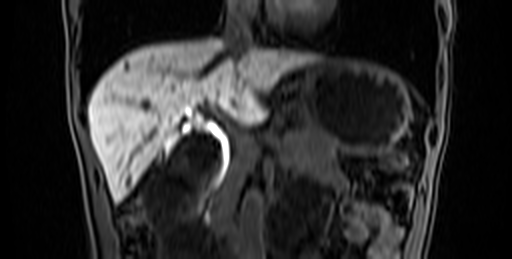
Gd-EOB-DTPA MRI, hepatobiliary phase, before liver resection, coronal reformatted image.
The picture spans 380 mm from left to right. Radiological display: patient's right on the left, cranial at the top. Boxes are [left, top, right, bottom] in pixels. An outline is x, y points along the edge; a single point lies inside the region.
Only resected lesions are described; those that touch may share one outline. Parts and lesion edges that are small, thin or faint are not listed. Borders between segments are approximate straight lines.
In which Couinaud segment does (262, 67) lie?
Segment II.
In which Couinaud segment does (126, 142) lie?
Segment V.
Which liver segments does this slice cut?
Segments I, II, IV, V and VIII.